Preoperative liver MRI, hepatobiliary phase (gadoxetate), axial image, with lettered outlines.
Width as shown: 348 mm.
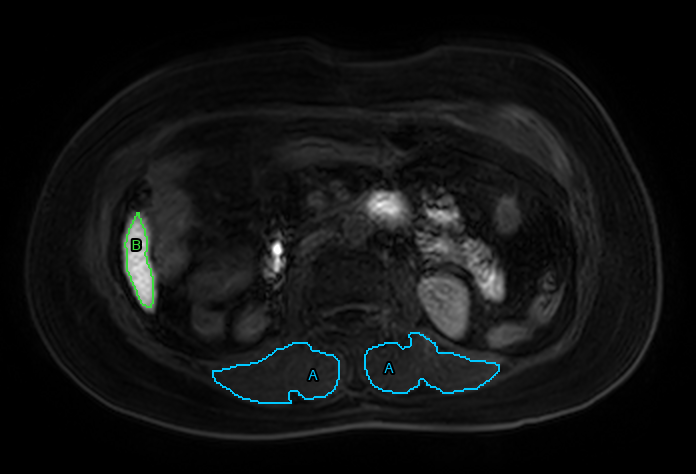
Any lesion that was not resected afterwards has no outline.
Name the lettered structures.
A: back muscle group (paraspinal)
B: liver